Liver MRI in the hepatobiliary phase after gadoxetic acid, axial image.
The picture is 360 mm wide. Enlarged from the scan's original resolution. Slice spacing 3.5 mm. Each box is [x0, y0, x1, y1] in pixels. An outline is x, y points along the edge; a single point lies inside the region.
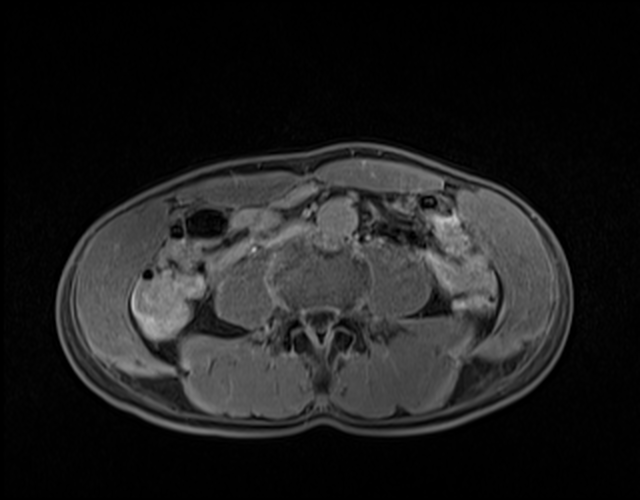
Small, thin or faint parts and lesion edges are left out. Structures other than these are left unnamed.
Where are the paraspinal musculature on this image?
Right paraspinal musculature: [186, 352, 309, 417]. The left paraspinal musculature is seen at [332, 334, 457, 413].